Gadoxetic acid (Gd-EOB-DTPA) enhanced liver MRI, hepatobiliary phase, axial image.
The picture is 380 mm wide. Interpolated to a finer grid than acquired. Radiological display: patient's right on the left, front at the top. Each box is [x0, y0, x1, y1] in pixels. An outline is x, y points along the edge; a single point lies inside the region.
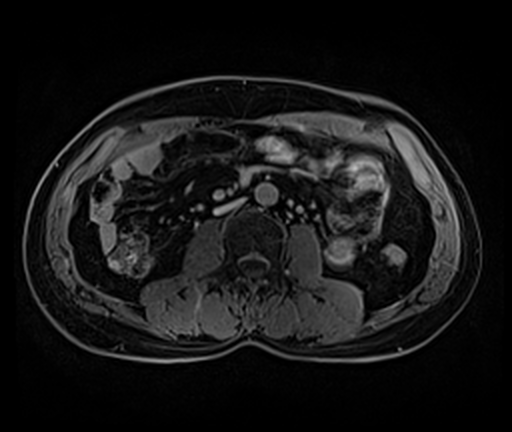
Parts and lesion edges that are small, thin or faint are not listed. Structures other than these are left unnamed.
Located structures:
- Right paraspinal muscle group (erector spinae): outline 188,288 205,288 220,298 227,288 241,296 239,313 229,303 225,306 237,322 231,337 216,339 207,329 178,333 148,319 148,308 172,298 185,302
- Left paraspinal muscle group (erector spinae): outline 298,292 307,294 316,304 351,325 333,335 320,333 298,337 291,331 283,337 266,335 256,317 260,304 272,296 279,296 282,302 291,300